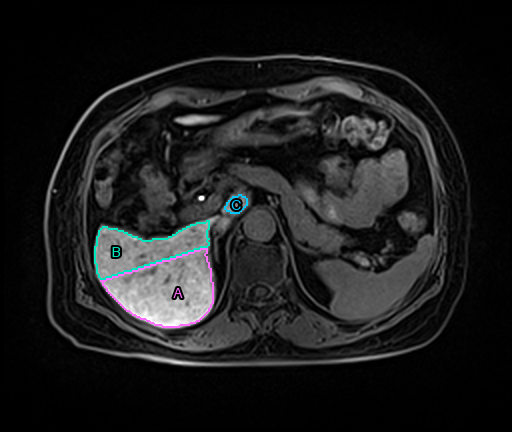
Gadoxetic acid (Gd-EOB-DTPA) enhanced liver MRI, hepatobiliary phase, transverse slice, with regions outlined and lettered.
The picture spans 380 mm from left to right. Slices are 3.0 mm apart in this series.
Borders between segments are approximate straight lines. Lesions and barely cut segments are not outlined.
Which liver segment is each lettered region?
A: Couinaud segment VI
B: Couinaud segment V
C: Couinaud segment I